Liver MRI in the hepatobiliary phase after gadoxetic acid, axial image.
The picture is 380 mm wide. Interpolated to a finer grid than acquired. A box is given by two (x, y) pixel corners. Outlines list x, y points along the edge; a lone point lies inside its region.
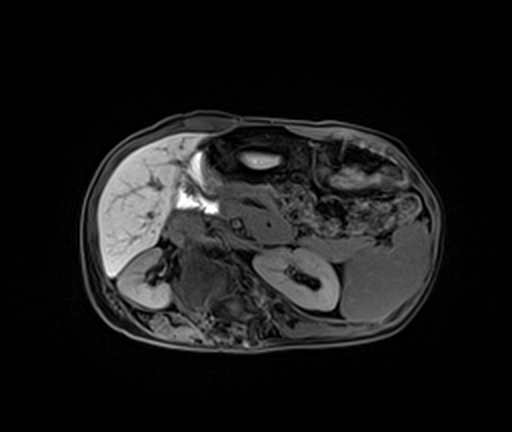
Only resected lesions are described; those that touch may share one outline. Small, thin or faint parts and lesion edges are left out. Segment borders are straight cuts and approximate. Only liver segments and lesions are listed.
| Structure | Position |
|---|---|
| Couinaud segment III | outline (246, 154) (263, 154) (264, 156) (275, 156) (279, 161) (275, 165) (272, 165) (271, 167) (264, 167) (263, 169) (256, 169) (255, 167) (250, 167) (244, 161) (244, 156) |
| Couinaud segment IV | outline (176, 134) (201, 134) (203, 137) (197, 142) (197, 145) (193, 148) (193, 151) (190, 151) (186, 155) (182, 151) (182, 148) (178, 145) (178, 142) (174, 139) |
| Couinaud segment V | outline (170, 136) (173, 136) (185, 155) (177, 160) (179, 173) (173, 184) (171, 207) (165, 219) (160, 219) (112, 183) (110, 178) (114, 170) (130, 154) |
| Couinaud segment VI | outline (108, 180) (163, 220) (157, 241) (136, 253) (115, 275) (108, 275) (104, 269) (98, 227) (100, 198) |
This slice passes through no resected lesion.